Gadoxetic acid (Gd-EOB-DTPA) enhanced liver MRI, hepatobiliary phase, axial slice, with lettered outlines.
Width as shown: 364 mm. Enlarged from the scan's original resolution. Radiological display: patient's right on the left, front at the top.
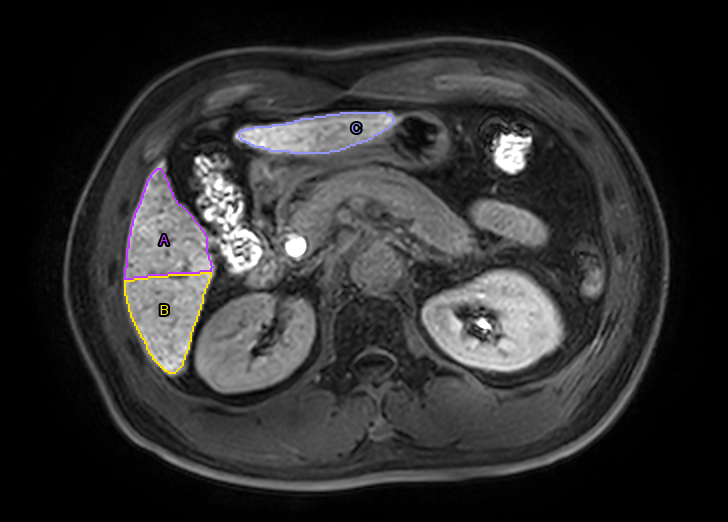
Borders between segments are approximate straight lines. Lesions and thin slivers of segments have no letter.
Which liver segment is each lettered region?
A: segment 5
B: segment 6
C: segment 3